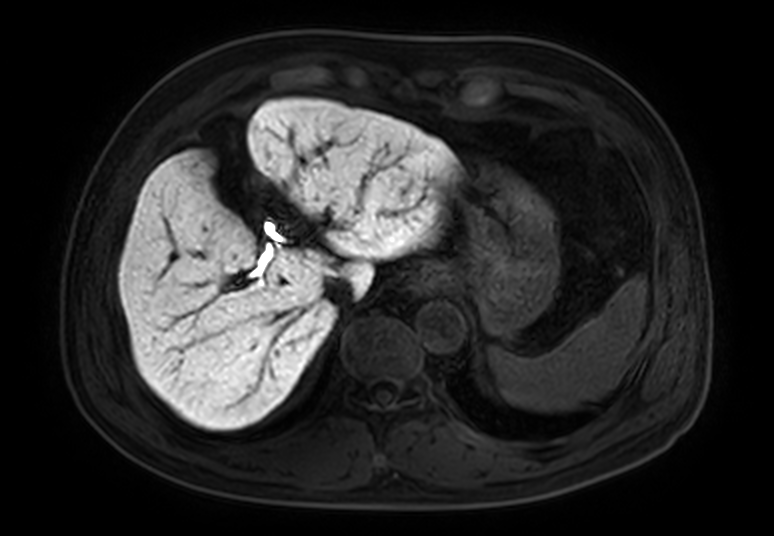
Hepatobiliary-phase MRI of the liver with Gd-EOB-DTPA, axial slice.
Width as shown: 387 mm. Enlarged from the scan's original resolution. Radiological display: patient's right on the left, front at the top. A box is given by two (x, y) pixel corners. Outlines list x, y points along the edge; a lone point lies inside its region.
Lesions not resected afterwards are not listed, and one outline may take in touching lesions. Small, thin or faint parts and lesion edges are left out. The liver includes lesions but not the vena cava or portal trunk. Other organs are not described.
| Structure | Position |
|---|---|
| liver | (120, 96)-(445, 425) |
| spleen | outline (632, 280) (645, 286) (645, 317) (639, 339) (605, 393) (563, 411) (518, 405) (502, 395) (488, 365) (490, 346) (516, 358) (545, 358) (593, 322) (614, 292) |